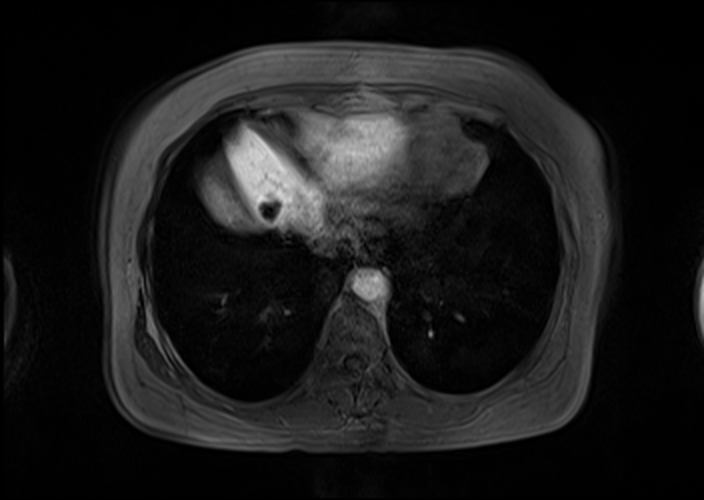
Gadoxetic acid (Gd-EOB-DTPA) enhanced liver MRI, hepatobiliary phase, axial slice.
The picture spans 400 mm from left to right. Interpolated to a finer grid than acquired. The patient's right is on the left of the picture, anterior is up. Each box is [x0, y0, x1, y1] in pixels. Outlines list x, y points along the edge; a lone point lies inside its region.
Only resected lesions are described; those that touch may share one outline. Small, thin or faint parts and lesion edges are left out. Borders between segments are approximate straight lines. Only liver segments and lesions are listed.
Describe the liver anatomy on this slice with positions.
S2: [346, 116, 403, 185]. S4 is seen at [310, 122, 345, 185]. S8: [210, 128, 321, 225].
This slice passes through no resected lesion.